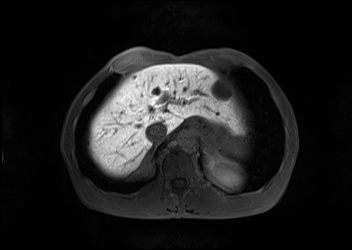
Liver MRI in the hepatobiliary phase after gadoxetic acid, transverse slice.
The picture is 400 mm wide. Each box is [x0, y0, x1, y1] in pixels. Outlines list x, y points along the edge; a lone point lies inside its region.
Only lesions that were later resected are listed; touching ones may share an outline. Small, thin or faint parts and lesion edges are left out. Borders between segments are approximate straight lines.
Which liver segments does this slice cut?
Couinaud segments I, II, IV, VII and VIII.
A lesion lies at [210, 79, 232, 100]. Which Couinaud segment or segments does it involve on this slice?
Couinaud segment II.
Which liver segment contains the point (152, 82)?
Couinaud segment IV.
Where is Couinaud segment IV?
Outline 164,63 175,63 171,112 167,107 171,103 170,94 165,91 155,101 161,111 156,115 128,77 140,69.
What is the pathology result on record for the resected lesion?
Hepatocellular carcinoma.